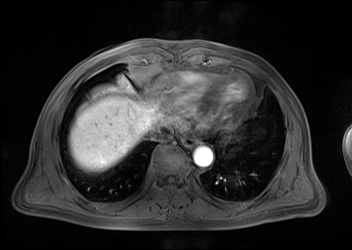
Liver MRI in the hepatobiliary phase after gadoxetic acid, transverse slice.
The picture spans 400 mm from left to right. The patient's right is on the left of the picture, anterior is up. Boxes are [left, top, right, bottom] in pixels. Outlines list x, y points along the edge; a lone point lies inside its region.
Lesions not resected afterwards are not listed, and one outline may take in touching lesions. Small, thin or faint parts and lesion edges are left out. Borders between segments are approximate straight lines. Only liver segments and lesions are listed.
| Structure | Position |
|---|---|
| Couinaud segment IV | outline 110,96 126,97 135,102 152,105 155,108 156,113 154,122 149,128 143,131 96,103 96,102 |
| Couinaud segment VII | outline 130,146 131,146 128,150 115,162 100,170 85,169 76,161 76,160 |
| Couinaud segment VIII | outline 94,103 144,132 133,145 75,160 70,146 70,133 79,112 |
This slice passes through no resected lesion.